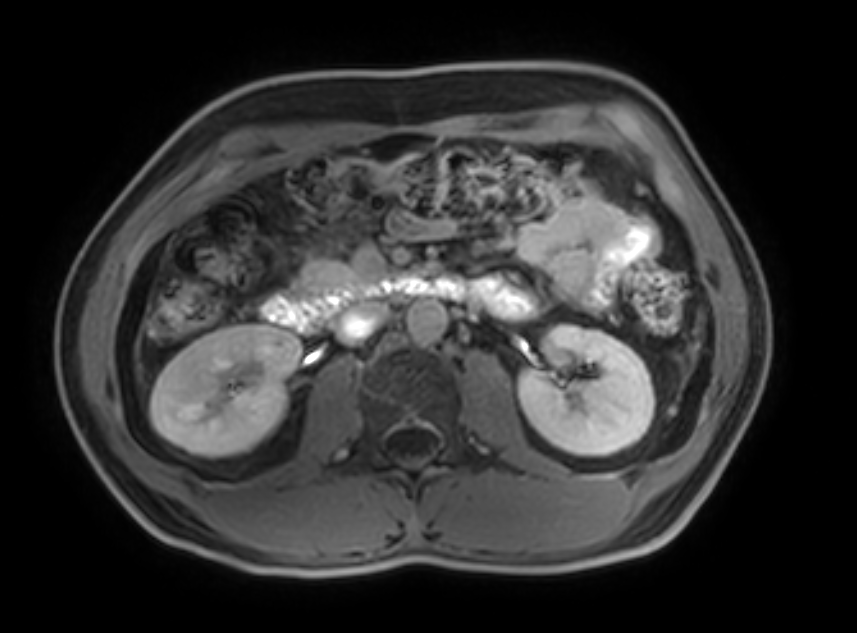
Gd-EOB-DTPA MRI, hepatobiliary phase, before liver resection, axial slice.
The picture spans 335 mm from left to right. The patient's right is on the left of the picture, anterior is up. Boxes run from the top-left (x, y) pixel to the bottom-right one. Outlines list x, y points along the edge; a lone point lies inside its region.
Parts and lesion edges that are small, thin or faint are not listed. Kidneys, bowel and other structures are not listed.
On this slice:
- Right back muscle group (paraspinal): (207, 479) to (408, 554)
- Left back muscle group (paraspinal): (421, 471) to (629, 549)